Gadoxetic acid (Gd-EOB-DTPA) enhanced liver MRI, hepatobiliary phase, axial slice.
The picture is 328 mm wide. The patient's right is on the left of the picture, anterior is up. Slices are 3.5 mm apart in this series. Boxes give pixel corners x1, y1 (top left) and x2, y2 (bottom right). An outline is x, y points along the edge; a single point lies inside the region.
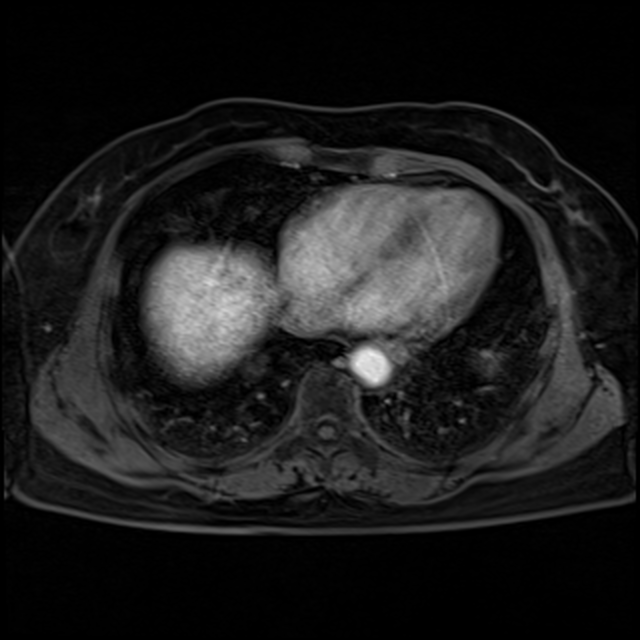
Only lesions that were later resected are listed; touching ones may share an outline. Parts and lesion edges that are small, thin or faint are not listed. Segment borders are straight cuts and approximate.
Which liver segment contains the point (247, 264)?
Segment IV.
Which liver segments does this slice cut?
Segments IV, VII and VIII.
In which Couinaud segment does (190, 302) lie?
Segment VIII.